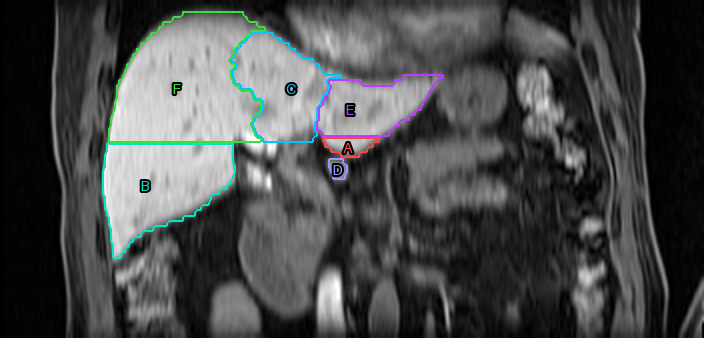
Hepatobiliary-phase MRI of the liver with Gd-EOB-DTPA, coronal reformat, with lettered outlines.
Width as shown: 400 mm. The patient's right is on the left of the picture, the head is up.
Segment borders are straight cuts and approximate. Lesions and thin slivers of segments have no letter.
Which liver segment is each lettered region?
A: segment III
B: segment V
C: segment IV
D: segment I
E: segment II
F: segment VIII